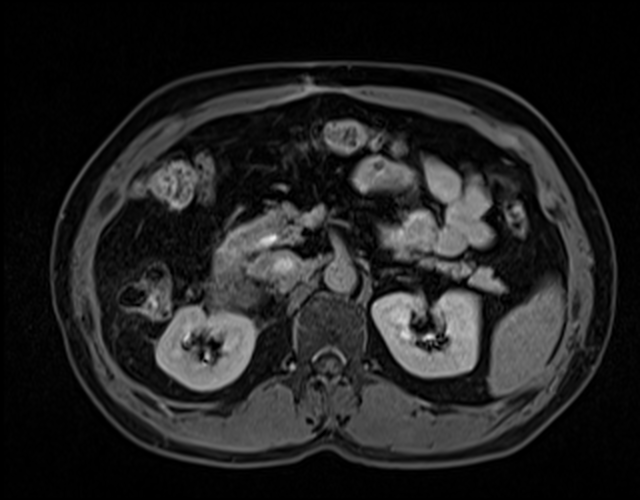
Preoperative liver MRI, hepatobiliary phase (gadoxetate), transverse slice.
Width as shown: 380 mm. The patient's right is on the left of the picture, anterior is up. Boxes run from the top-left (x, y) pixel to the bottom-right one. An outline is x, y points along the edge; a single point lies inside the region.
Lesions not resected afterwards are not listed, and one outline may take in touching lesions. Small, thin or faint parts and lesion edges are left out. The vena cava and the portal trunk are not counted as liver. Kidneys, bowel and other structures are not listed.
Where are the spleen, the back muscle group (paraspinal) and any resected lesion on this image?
Spleen: (490, 284) to (559, 393). The right back muscle group (paraspinal) is seen at (176, 384) to (321, 449). The left back muscle group (paraspinal) occupies (332, 384) to (489, 451). The hepatic lesion occupies (210, 252) to (311, 311), longest diameter 63 mm here.